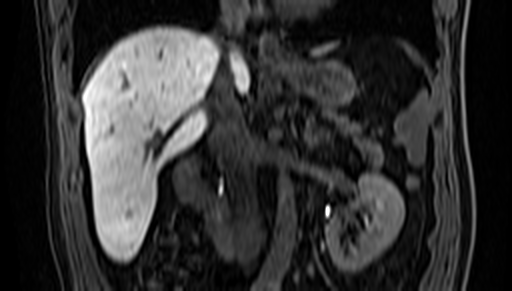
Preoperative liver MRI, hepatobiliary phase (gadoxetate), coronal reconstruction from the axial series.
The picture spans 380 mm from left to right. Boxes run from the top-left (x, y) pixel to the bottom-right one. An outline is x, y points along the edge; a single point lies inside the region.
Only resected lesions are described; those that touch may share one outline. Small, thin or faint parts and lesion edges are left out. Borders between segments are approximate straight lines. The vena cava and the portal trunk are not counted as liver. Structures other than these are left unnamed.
{"liver": "(82, 24) to (217, 258) and (230, 49) to (249, 92)", "spleen": "(396, 97) to (429, 165)"}
No resected lesion lies on this slice.